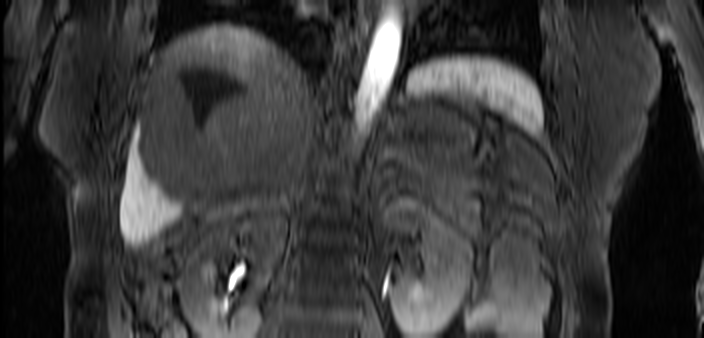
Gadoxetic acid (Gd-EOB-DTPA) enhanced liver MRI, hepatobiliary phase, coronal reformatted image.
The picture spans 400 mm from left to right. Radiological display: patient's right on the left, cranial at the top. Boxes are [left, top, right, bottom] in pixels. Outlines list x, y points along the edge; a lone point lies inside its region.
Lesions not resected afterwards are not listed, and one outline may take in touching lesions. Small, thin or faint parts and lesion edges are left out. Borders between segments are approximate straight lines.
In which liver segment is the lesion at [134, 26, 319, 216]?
Couinaud segment VII, partly also Couinaud segment VI.
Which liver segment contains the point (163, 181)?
Couinaud segment VI.
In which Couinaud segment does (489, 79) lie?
Couinaud segment II.
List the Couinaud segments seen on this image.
Couinaud segments II, VI and VII.
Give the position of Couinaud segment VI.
Outline 130,143 313,146 307,149 301,178 294,189 285,191 284,200 221,200 218,205 203,205 198,216 169,221 157,228 156,237 133,247 120,225.
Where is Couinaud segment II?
Outline 433,58 500,58 510,63 535,85 545,125 540,131 527,131 506,110 487,105 474,94 411,94 406,85 412,70 424,69.
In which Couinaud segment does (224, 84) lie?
Couinaud segment VII.
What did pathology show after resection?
Hepatic hemangioma.